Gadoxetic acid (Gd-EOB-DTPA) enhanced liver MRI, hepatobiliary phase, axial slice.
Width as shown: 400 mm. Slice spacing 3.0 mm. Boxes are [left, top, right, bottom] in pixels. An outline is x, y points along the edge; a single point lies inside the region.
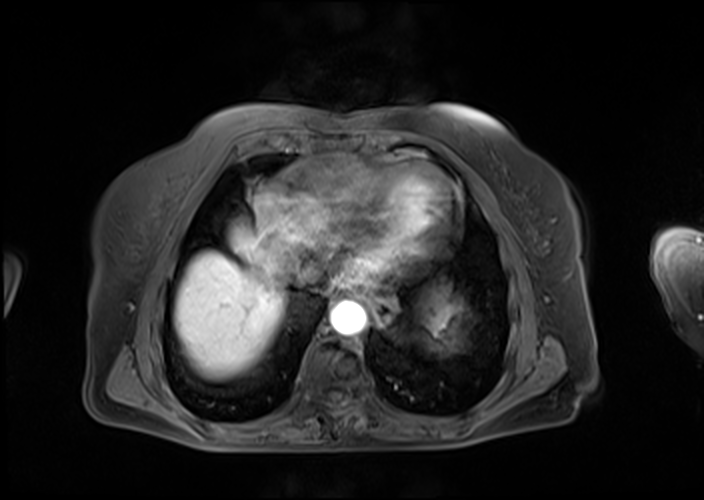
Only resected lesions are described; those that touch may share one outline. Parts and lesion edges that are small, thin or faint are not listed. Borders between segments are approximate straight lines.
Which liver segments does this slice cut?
Couinaud segments VII and VIII.
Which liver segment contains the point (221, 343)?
Couinaud segment VII.